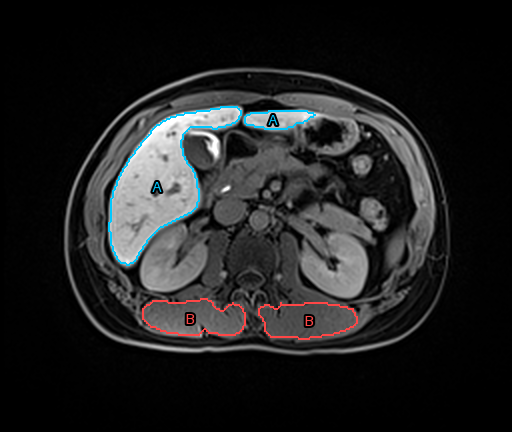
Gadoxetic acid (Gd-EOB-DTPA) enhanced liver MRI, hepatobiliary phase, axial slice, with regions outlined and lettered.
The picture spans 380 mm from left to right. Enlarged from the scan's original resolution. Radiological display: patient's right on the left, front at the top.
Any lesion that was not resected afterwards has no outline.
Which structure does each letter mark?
A: liver
B: paraspinal musculature